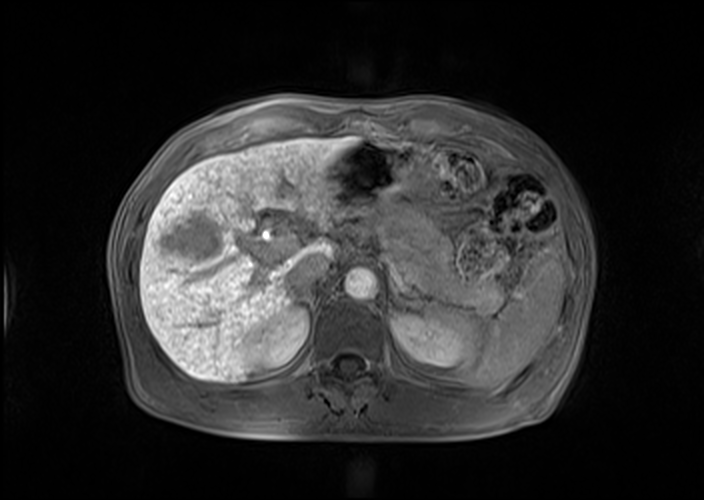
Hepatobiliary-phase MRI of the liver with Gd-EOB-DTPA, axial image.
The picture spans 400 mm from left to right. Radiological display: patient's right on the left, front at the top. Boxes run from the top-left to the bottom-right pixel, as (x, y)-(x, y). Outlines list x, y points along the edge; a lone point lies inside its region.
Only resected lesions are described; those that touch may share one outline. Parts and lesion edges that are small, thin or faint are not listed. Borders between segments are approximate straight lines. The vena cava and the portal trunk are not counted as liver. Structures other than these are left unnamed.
Liver: outline (300, 138) (351, 140) (327, 170) (335, 188) (333, 207) (325, 221) (299, 207) (252, 211) (255, 229) (247, 255) (273, 272) (318, 238) (333, 251) (308, 253) (283, 274) (285, 305) (253, 336) (241, 381) (194, 377) (162, 349) (144, 315) (140, 260) (150, 218) (164, 192) (192, 166). The spleen is seen at outline (542, 252) (555, 256) (561, 272) (559, 307) (555, 308) (551, 325) (547, 326) (543, 341) (529, 354) (527, 361) (521, 362) (519, 369) (495, 385) (478, 385) (478, 368) (490, 326) (508, 302) (520, 299) (524, 272). The liver lesion lies at outline (188, 208) (207, 208) (209, 217) (221, 226) (225, 243) (219, 257) (196, 263) (189, 257) (168, 255) (162, 251) (162, 236) (171, 232) (174, 226) (186, 223), located in Couinaud segment V, longest diameter 38 mm here, hypointense to the surrounding liver.